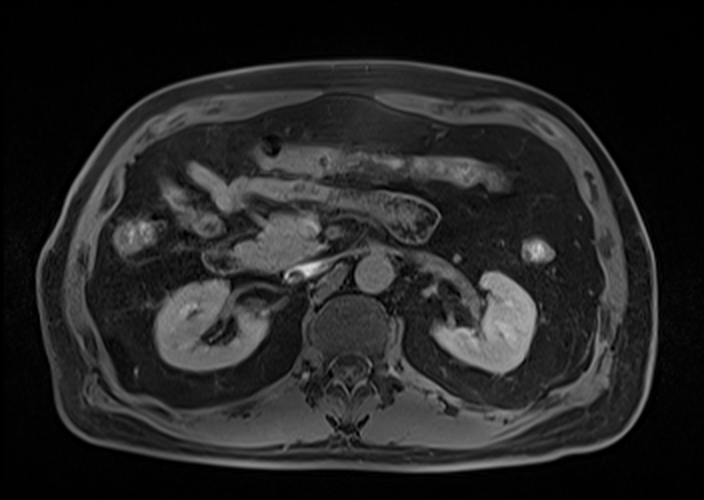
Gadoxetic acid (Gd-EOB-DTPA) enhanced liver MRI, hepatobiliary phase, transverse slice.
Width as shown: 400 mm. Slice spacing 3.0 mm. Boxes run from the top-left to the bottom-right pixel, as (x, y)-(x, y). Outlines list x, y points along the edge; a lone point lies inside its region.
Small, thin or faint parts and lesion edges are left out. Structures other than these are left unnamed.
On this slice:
- Right back muscle group (paraspinal): outline (294, 390) (303, 392) (310, 406) (315, 406) (320, 398) (333, 398) (339, 404) (341, 413) (337, 419) (329, 420) (329, 435) (313, 441) (248, 445) (208, 439) (198, 433) (200, 422) (249, 416)
- Left back muscle group (paraspinal): outline (404, 386) (421, 390) (424, 396) (437, 394) (448, 414) (475, 412) (495, 420) (499, 431) (487, 439) (449, 445) (364, 439) (360, 435) (364, 422) (354, 417) (360, 400) (375, 394) (385, 406)